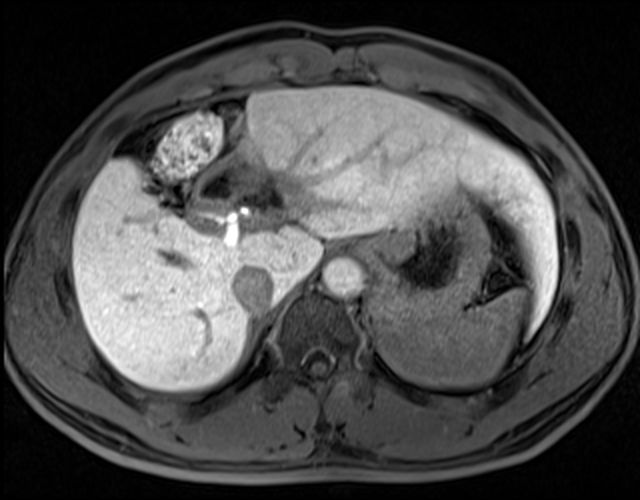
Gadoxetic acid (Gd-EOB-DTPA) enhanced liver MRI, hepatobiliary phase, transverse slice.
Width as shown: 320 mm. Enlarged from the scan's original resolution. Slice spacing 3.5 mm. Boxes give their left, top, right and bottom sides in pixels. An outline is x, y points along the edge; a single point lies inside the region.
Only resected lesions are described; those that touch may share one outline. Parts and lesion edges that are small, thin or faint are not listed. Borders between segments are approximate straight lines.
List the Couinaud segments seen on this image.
Segments I, III, VII and VIII.
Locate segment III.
Outline (328, 86) (375, 88) (429, 106) (495, 142) (533, 174) (553, 212) (557, 250) (555, 287) (535, 329) (532, 254) (508, 200) (495, 191) (458, 183) (405, 221) (341, 237) (320, 239) (292, 217) (250, 139) (248, 102) (262, 92).
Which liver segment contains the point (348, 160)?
Segment III.
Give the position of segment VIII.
Outline (116, 160) (129, 162) (143, 191) (192, 230) (217, 236) (228, 244) (243, 242) (241, 255) (245, 265) (235, 272) (233, 279) (76, 227) (80, 208) (94, 180) (108, 162).
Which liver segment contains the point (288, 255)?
Segment I.
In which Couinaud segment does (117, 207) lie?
Segment VIII.